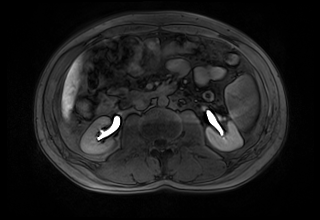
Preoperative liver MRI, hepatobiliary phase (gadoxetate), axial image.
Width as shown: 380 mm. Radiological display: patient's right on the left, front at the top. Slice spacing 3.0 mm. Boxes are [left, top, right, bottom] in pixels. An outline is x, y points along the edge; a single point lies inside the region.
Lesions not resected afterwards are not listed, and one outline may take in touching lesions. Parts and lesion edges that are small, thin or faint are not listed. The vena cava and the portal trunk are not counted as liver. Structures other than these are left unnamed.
Liver: outline 76,60 77,60 78,62 77,73 76,74 77,84 73,93 72,103 68,111 68,114 67,116 65,116 63,113 63,107 62,106 62,98 63,97 63,92 64,91 64,86 65,85 65,82 69,73 69,71 73,63. Spleen: outline 243,75 249,75 252,78 257,91 256,113 246,129 237,125 226,104 226,88. The right back muscle group (paraspinal) lies at outline 139,156 147,156 158,161 160,174 157,175 155,179 130,184 102,177 100,167 103,163 118,160 127,161. Left back muscle group (paraspinal): outline 181,154 191,155 194,158 223,161 226,166 226,170 223,174 211,180 202,182 194,182 192,180 183,181 168,173 168,159 171,156.
No lesion that was later resected is cut by this slice.